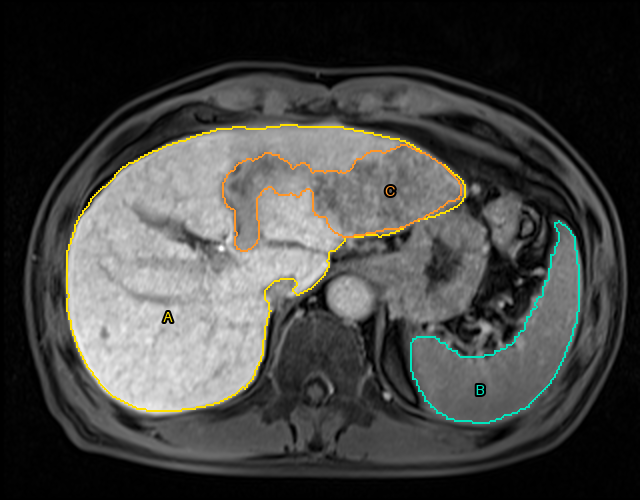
Gd-EOB-DTPA MRI, hepatobiliary phase, before liver resection, axial slice, with regions outlined and lettered.
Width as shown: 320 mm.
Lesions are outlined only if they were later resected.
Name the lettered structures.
A: liver
B: spleen
C: lesion (later resected)